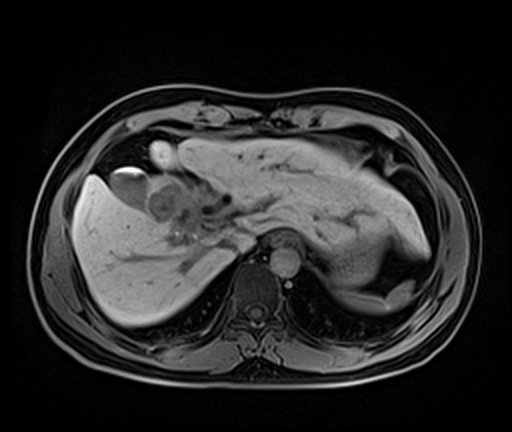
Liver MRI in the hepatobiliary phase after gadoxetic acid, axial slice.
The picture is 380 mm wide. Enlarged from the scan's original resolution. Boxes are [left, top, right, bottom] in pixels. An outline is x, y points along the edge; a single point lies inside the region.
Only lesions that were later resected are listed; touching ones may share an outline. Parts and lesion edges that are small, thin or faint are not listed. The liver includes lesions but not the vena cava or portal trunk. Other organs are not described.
Liver: box [72, 138, 429, 325]. The spleen lies at outline 404,282 415,283 407,299 389,311 364,311 357,307 350,307 332,293 332,290 336,292 355,292 356,294 377,296 383,300 394,288. The lesion lies at outline 172,180 201,206 201,217 187,231 170,231 171,217 163,223 158,223 148,211 150,194 171,184, measuring 42 mm on this slice.